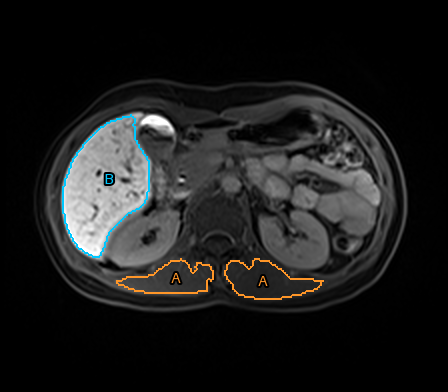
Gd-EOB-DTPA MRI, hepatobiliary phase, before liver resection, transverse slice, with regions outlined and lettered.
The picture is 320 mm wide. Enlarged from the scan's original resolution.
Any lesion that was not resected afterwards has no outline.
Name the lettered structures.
A: back muscle group (paraspinal)
B: liver